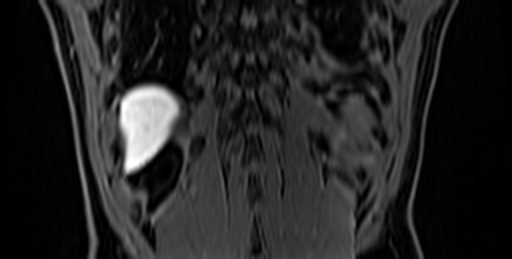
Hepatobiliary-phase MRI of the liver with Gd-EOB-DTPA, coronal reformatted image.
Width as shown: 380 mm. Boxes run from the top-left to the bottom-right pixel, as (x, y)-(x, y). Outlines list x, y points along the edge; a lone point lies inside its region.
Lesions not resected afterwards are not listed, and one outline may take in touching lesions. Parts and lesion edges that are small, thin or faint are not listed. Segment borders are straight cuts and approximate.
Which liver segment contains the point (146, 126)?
S6.
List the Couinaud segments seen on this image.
S6 and S7.